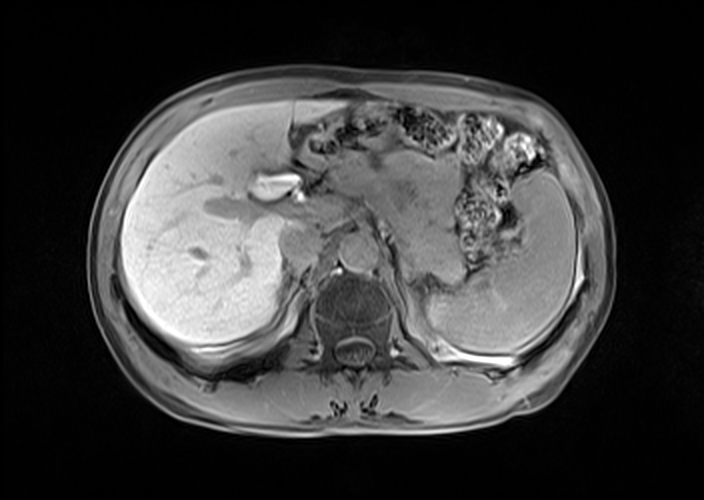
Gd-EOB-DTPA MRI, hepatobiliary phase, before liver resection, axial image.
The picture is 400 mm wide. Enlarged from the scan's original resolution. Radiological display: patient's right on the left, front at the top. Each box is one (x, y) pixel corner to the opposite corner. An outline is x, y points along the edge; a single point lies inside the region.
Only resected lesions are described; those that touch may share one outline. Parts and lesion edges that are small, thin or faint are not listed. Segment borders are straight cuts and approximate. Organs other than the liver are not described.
S3 is seen at outline 294,100 345,100 347,103 337,111 330,111 319,119 298,125 292,123. S4 occupies outline 282,100 291,102 287,159 256,165 247,189 184,133 186,126 212,112 240,104. S5 lies at outline 180,130 245,190 243,201 256,216 267,216 272,212 281,216 283,225 279,230 279,241 126,279 122,255 124,214 148,166. S6 is seen at outline 274,242 279,242 281,252 279,305 263,327 233,341 192,343 176,339 150,319 128,285 128,280.
No lesion that was later resected is cut by this slice.